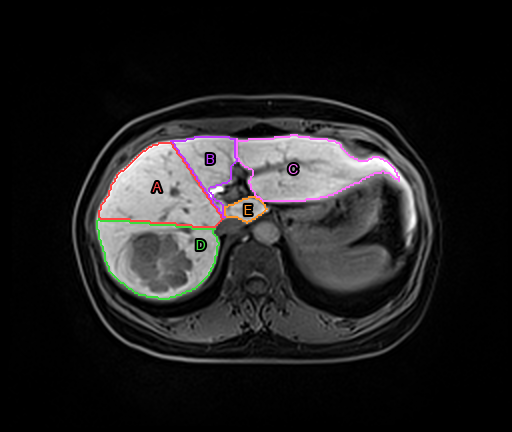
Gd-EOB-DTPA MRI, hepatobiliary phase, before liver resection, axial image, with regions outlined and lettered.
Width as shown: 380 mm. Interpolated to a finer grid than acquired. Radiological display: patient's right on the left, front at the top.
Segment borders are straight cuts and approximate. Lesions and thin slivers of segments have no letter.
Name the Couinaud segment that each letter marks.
A: segment VIII
B: segment IV
C: segment III
D: segment VII
E: segment I